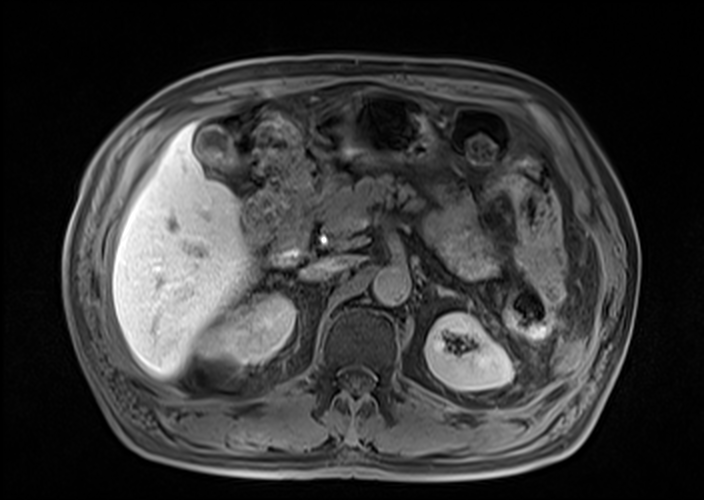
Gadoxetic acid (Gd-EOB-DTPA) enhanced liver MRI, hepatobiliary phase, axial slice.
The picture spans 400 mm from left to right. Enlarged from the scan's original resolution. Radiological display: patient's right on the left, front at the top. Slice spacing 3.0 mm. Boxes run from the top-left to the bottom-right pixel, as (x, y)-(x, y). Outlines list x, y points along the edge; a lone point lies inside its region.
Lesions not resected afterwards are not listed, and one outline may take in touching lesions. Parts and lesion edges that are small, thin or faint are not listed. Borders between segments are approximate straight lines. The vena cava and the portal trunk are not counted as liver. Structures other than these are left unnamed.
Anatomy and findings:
- Liver: outline (184, 128) (191, 128) (191, 153) (199, 162) (203, 175) (225, 186) (235, 198) (239, 237) (245, 248) (245, 267) (229, 297) (193, 336) (181, 373) (171, 379) (158, 379) (144, 371) (126, 341) (114, 307) (112, 278) (130, 212) (156, 173) (172, 140)
- Right paraspinal musculature: outline (294, 394) (311, 398) (309, 417) (316, 424) (326, 412) (337, 414) (343, 424) (341, 433) (337, 437) (328, 435) (303, 449) (270, 445) (263, 451) (224, 451) (190, 441) (176, 425) (190, 414) (218, 418) (255, 414) (274, 398)
- Left paraspinal musculature: outline (396, 406) (421, 406) (437, 416) (438, 424) (450, 428) (460, 424) (466, 428) (513, 424) (517, 435) (507, 445) (495, 449) (388, 455) (378, 451) (373, 443) (362, 441) (360, 428) (366, 420) (376, 416) (386, 428) (393, 426)
This slice passes through no resected lesion.